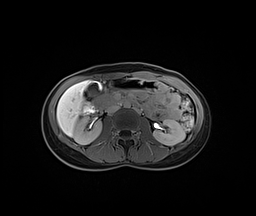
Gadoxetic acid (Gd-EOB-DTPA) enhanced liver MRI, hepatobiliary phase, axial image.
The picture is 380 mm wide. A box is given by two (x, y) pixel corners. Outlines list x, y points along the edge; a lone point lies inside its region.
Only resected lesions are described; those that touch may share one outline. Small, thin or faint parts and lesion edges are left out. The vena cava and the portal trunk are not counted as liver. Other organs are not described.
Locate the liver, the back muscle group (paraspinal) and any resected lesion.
The liver lies at (57, 82)-(86, 135). The right back muscle group (paraspinal) occupies (86, 145)-(124, 162). The left back muscle group (paraspinal) occupies (130, 144)-(168, 162).
No lesion that was later resected is cut by this slice.